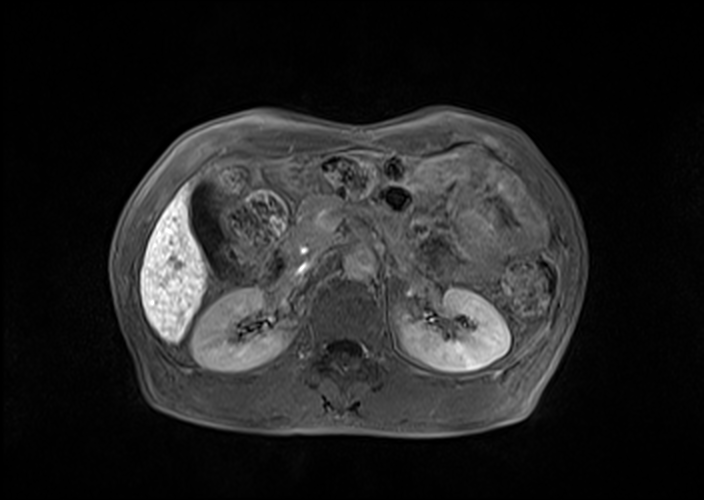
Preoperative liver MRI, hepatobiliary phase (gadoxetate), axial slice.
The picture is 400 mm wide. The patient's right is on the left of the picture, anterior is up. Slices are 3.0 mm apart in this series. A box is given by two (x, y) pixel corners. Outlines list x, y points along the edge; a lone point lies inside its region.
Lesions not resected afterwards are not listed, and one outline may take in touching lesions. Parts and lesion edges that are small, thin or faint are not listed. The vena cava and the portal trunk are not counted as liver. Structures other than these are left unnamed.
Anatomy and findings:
- Liver: outline (184, 182) (189, 186) (187, 227) (205, 264) (205, 285) (199, 296) (199, 309) (193, 312) (179, 341) (170, 343) (156, 333) (148, 319) (140, 291) (140, 270) (158, 220)
- Right back muscle group (paraspinal): (288, 394)
- Left back muscle group (paraspinal): (400, 399)
No lesion that was later resected is cut by this slice.